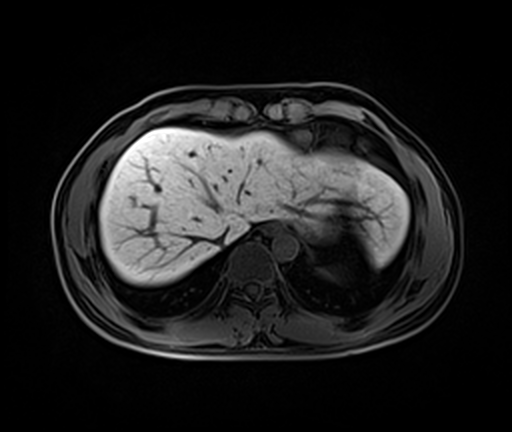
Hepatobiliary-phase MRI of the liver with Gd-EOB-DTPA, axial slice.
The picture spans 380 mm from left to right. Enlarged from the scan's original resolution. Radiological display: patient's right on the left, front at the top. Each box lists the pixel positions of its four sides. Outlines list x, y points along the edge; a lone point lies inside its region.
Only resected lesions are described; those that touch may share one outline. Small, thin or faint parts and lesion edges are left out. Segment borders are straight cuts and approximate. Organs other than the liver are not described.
Couinaud segment I: outline (230, 212) (235, 212) (240, 216) (245, 216) (249, 220) (249, 227) (241, 235) (238, 235) (235, 239) (232, 239) (228, 245) (228, 242) (226, 241) (228, 232) (226, 231) (224, 220) (226, 219) (226, 214) (229, 214). Couinaud segment II: outline (220, 132) (234, 138) (273, 132) (304, 152) (345, 154) (391, 174) (409, 200) (409, 215) (389, 261) (372, 265) (364, 232) (345, 201) (335, 206) (325, 231) (309, 239) (287, 215) (248, 219) (228, 213). Couinaud segment IV: outline (168, 126) (219, 134) (227, 213) (208, 203) (161, 167) (132, 149) (142, 136). Couinaud segment VII lies at outline (100, 234) (211, 238) (217, 244) (217, 251) (208, 255) (193, 269) (186, 271) (179, 279) (155, 285) (134, 283) (118, 275) (112, 260) (108, 259) (104, 251). Couinaud segment VIII lies at outline (130, 148) (223, 212) (225, 229) (215, 237) (100, 233) (98, 202) (102, 197) (104, 184) (110, 170).
This slice passes through no resected lesion.